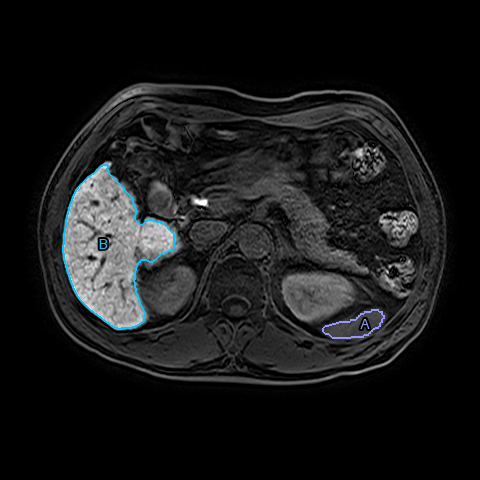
Liver MRI in the hepatobiliary phase after gadoxetic acid, axial image, with regions outlined and lettered.
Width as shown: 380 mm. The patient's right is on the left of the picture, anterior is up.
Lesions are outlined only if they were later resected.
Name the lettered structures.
A: spleen
B: liver